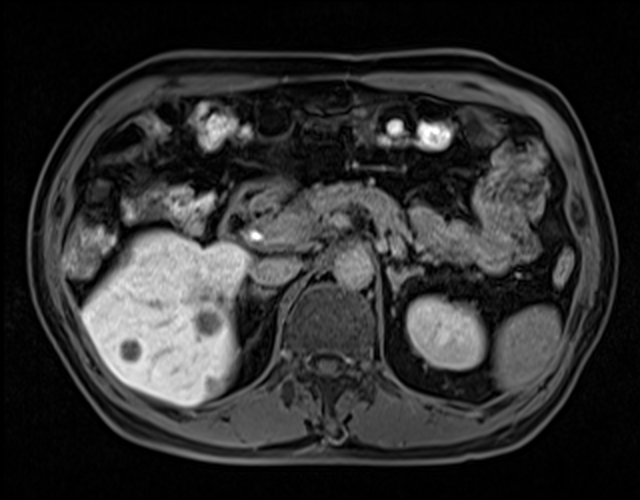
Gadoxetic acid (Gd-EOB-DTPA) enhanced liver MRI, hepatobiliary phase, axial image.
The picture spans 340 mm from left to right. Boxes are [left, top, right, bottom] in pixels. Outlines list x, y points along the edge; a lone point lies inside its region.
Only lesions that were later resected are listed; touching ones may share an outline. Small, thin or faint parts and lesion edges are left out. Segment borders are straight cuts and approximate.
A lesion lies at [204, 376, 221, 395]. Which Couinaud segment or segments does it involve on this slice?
Segment 6.
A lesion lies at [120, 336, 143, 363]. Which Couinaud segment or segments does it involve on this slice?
Segment 6.
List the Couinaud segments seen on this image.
Segments 5 and 6.
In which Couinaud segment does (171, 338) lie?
Segment 6.
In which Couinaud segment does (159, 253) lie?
Segment 5.
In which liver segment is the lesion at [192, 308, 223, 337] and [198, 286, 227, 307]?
Segment 6.